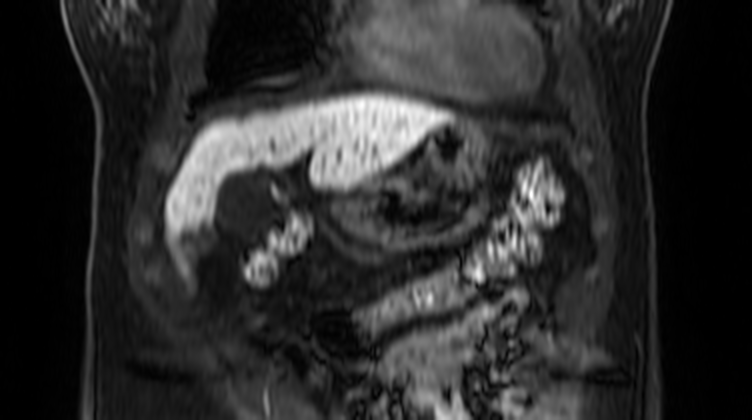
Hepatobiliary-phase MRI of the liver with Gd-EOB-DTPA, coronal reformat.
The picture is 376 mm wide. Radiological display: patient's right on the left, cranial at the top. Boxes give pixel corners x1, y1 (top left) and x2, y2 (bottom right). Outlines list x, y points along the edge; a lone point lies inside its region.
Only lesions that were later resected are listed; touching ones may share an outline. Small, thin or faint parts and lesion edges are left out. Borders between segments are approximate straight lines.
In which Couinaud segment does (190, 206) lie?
S5.
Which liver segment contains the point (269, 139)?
S4.
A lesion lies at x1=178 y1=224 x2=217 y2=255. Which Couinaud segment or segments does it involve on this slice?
S5.
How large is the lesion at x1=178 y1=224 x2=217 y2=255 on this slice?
About 21 mm.
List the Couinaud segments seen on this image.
S2, S3, S4, S5 and S8.
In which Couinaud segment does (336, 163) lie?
S3.
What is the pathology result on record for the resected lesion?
Hepatocellular carcinoma.